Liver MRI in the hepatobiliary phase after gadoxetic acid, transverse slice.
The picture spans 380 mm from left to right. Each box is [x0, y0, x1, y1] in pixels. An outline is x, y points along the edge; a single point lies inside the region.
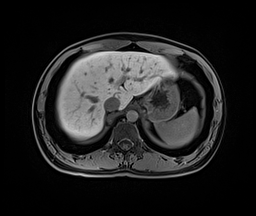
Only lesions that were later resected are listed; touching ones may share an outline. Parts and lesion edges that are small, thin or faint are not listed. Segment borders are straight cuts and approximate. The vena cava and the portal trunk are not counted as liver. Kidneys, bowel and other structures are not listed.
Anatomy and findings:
- Liver: outline 105,51 143,52 162,56 172,66 175,71 175,75 163,77 145,91 133,95 128,103 121,109 119,108 120,103 116,97 112,95 107,98 103,103 104,114 100,130 83,139 74,138 61,126 59,121 57,99 60,86 69,69 76,61 94,53
- Spleen: outline 193,107 196,108 198,116 196,129 193,135 187,141 181,144 171,144 162,139 158,134 154,124 170,122 171,120 181,117 187,113